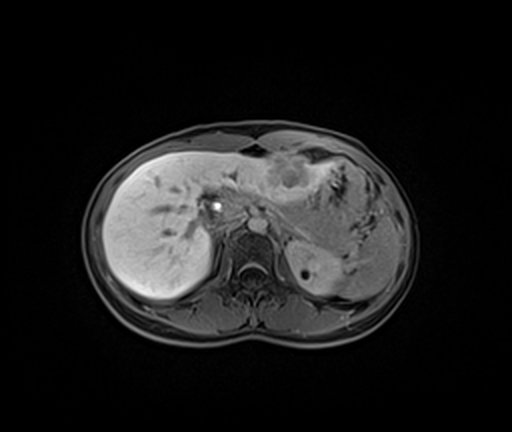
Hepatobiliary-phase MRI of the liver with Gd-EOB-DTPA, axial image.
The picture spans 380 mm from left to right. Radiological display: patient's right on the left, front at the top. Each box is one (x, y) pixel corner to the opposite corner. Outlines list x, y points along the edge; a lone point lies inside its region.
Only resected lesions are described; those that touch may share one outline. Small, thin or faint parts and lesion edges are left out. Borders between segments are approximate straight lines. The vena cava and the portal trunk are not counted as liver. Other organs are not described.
The liver lies at outline 180,152 231,152 248,158 297,152 308,164 327,164 329,169 301,199 272,199 242,187 237,171 229,174 229,183 204,189 195,200 195,217 187,231 199,226 209,238 205,275 177,295 148,297 128,287 112,271 104,247 104,220 116,190 134,170 154,158. The spleen is seen at outline 384,218 389,218 395,228 395,269 377,293 359,299 346,299 342,295 342,286 346,278 360,265 364,240. The right paraspinal musculature is seen at outline 212,296 221,296 222,304 226,298 235,298 236,302 241,302 247,308 245,321 229,331 202,331 178,325 168,317 168,312 174,310 193,312. Left paraspinal musculature: outline 290,296 303,296 318,312 333,314 337,321 319,331 278,331 268,327 266,320 260,317 262,304 275,302 278,306 283,306. The liver lesion is seen at outline 274,152 297,152 307,160 307,183 303,187 280,189 266,177 266,158, lying in Couinaud segment III, longest diameter 36 mm here, hypointense to the surrounding liver.